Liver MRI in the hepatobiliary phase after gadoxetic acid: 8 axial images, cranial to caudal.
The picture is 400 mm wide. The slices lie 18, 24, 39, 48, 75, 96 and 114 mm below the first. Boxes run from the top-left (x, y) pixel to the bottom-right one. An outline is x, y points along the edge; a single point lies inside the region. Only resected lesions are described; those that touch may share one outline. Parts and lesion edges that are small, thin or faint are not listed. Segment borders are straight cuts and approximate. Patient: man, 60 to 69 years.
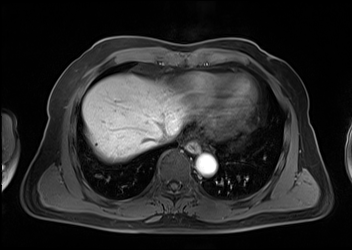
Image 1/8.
Cuts segments IV, VII and VIII.
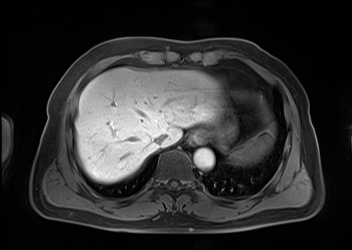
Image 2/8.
Cuts segments I, II, IV, VII and VIII.
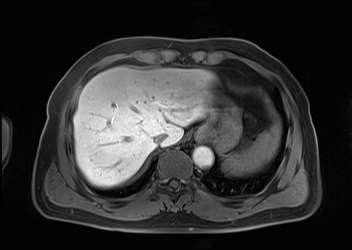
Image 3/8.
Cuts segments I, II, IV, VII and VIII.
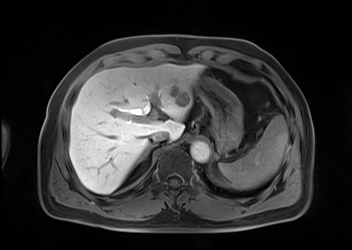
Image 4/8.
Cuts segments I, II, IV, VII and VIII. Hepatic lesion at (170, 84) to (190, 106), located in segment II, measuring 30 mm on this slice, hypointense to the surrounding liver.
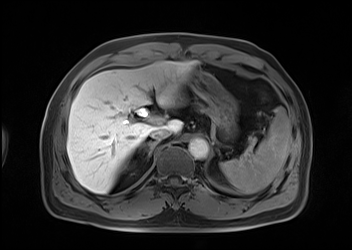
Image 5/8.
Cuts segments I, III, IV, VII and VIII.
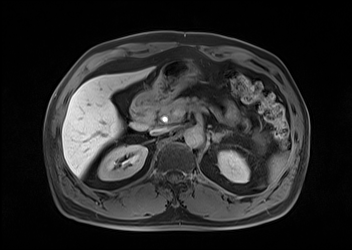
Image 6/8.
Cuts segments IV, V and VI.
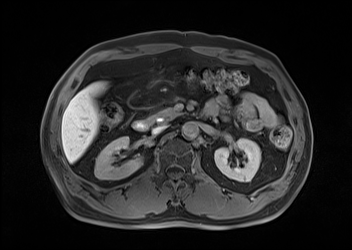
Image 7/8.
Cuts segments V and VI.
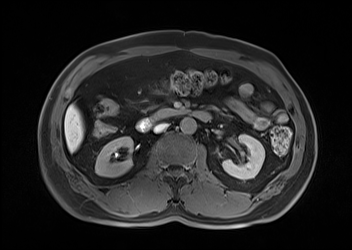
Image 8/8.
Cuts the liver.
Overall: hepatic lesion in segment II, partly also segment III, up to 30 mm across; later resected. Pathology after resection: hepatic metastasis.